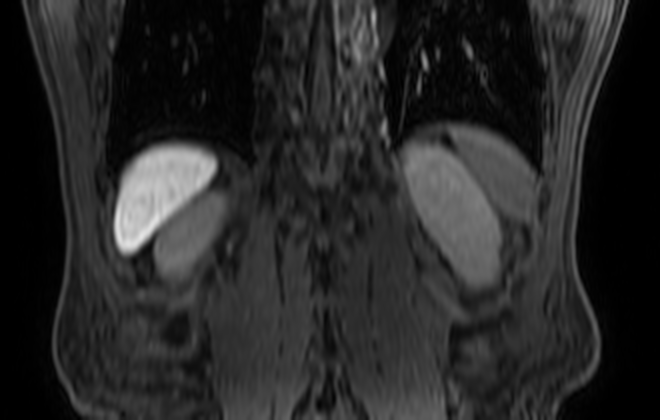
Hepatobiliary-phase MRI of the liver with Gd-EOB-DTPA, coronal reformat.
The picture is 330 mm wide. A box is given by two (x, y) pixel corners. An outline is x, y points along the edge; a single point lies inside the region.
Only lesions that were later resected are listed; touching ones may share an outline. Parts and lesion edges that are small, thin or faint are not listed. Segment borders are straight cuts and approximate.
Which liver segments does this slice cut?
Segments VI and VII.
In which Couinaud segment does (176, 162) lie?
Segment VII (right posterior section, superior).
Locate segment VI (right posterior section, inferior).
Outline (125, 180) (207, 180) (207, 182) (170, 215) (167, 215) (138, 247) (132, 251) (123, 251) (116, 238) (114, 221) (118, 197).
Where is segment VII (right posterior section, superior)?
Outline (169, 144) (184, 144) (187, 148) (198, 148) (210, 156) (215, 161) (215, 166) (209, 178) (126, 179) (139, 156) (150, 152) (153, 148) (166, 148).
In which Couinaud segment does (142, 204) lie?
Segment VI (right posterior section, inferior).